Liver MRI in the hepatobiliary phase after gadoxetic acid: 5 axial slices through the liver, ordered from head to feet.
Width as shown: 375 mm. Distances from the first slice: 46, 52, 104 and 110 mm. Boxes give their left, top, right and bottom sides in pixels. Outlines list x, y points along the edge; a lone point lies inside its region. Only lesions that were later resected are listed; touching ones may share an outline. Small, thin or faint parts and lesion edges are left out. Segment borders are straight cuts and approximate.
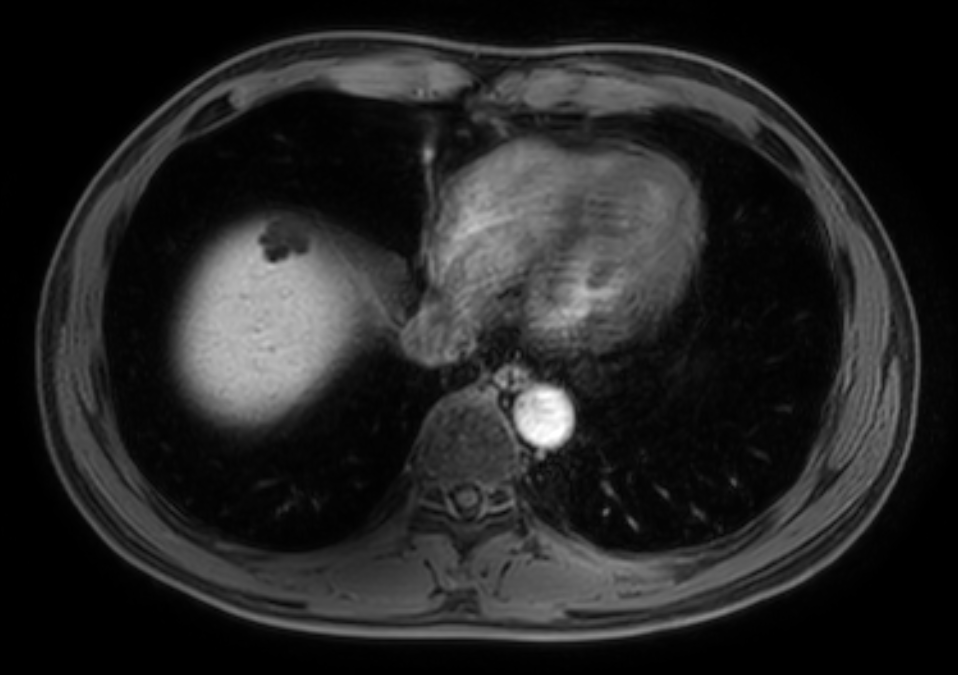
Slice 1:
Cuts segments IV, VII and VIII.
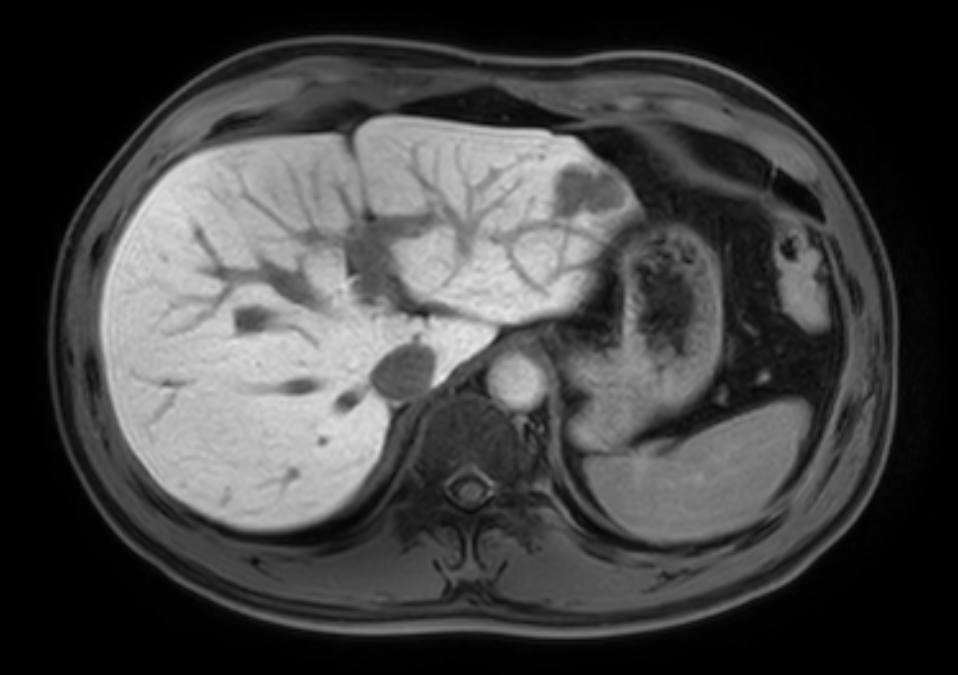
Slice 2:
Cuts segments I, III, IV, VII and VIII. Lesion at left=553, top=163, right=626, bottom=218, located in segment III, longest diameter 30 mm here, hypointense relative to the liver.
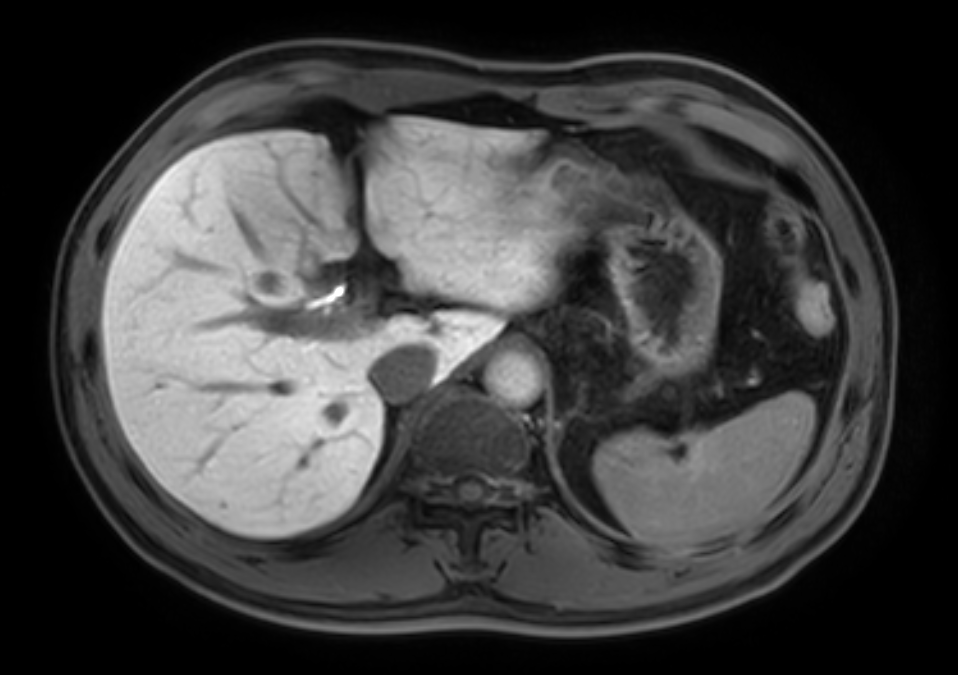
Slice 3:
Cuts segments I, III, IV, V and VI. Lesion at left=552, top=166, right=592, bottom=203, located in segment III, measuring 18 mm on this slice, hypointense to the surrounding liver.
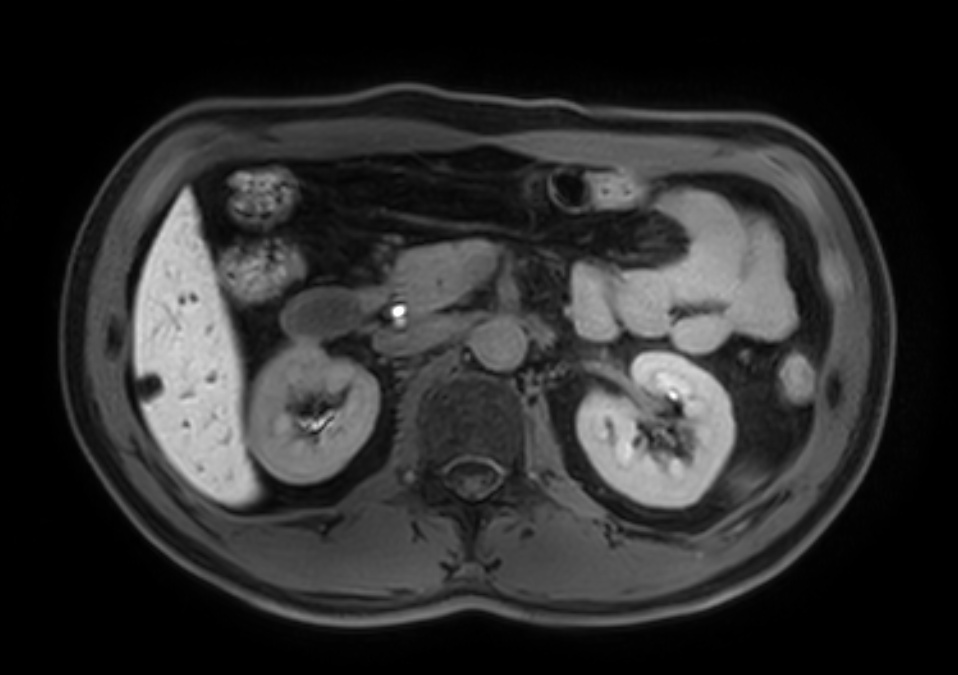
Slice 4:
Cuts segments V and VI.
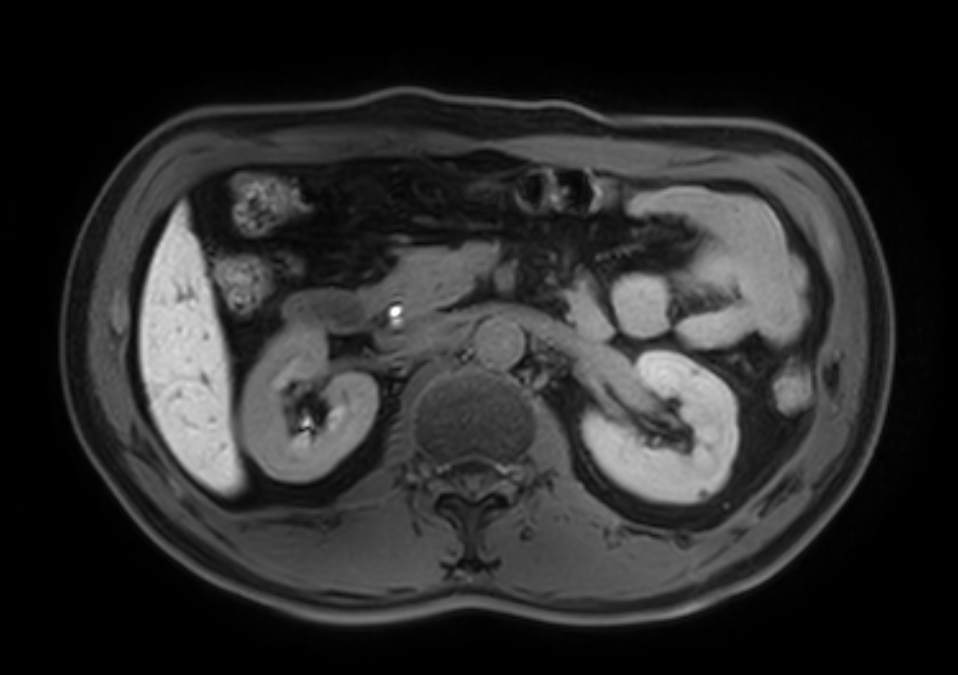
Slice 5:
Cuts segments V and VI.
Overall: lesion in segments II and III, up to 30 mm across; later resected. Pathology result on record: hepatocellular carcinoma.